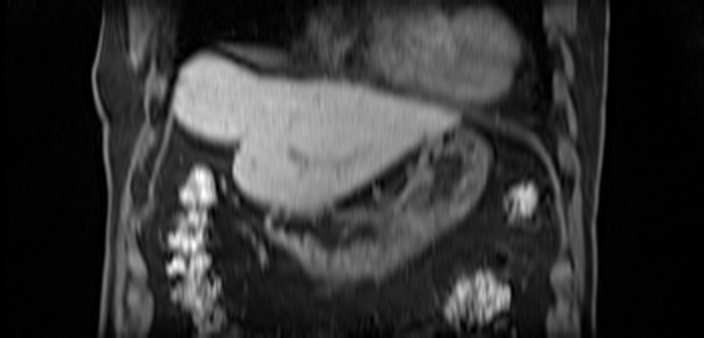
Liver MRI in the hepatobiliary phase after gadoxetic acid, coronal reformat.
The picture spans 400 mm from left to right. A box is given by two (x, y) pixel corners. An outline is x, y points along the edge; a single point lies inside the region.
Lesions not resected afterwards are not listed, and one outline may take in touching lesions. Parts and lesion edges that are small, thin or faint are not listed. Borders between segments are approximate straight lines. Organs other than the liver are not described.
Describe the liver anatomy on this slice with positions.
Couinaud segment II: outline (314, 85) (365, 85) (397, 100) (442, 106) (454, 111) (457, 120) (454, 126) (228, 125) (263, 121) (297, 100) (310, 100) (304, 91). Couinaud segment III: outline (227, 126) (445, 130) (423, 136) (382, 173) (373, 173) (368, 184) (341, 194) (332, 205) (273, 205) (270, 200) (253, 200) (236, 183) (232, 165) (242, 143) (234, 141). Couinaud segment IV lies at outline (189, 58) (224, 58) (259, 79) (278, 79) (281, 85) (313, 85) (303, 91) (311, 98) (297, 99) (294, 105) (285, 105) (263, 120) (229, 120) (225, 130) (232, 142) (193, 142) (194, 133) (185, 131) (168, 114) (172, 85).
No resected lesion lies on this slice.